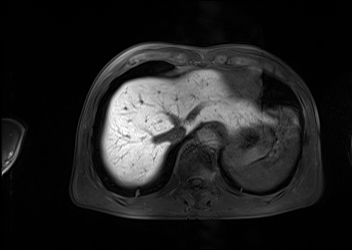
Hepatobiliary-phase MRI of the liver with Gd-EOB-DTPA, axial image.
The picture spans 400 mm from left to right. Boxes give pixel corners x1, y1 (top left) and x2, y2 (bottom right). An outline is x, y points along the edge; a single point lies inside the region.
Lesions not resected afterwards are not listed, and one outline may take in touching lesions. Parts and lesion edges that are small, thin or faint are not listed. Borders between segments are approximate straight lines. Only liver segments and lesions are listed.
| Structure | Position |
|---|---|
| segment I | outline 186,120 192,120 196,123 195,126 187,134 186,134 186,129 180,124 180,121 185,121 |
| segment II | outline 223,83 234,98 250,103 263,116 270,119 271,122 259,120 255,123 242,126 231,132 224,123 218,120 200,121 197,123 192,119 188,119 |
| segment IV | outline 201,70 211,70 216,72 223,82 185,120 179,120 171,116 131,81 144,78 177,80 |
| segment VII | outline 154,141 167,142 168,145 163,153 161,162 156,172 148,180 142,183 124,183 114,175 105,161 104,157 106,156 |
| segment VIII | outline 130,81 173,118 172,127 157,135 153,141 104,156 103,136 111,101 120,88 |
This slice passes through no resected lesion.